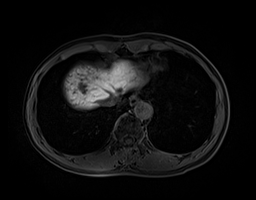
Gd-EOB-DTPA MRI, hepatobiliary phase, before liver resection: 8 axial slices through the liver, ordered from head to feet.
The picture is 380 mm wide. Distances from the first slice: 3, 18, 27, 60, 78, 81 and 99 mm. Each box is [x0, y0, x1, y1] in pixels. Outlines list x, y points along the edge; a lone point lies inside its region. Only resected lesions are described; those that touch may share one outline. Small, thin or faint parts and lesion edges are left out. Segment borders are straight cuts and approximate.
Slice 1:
Seen here: segments II, IV, VII and VIII. Focal liver lesion at [78, 82, 86, 93], located in segment VIII, longest diameter 19 mm here, darker than the surrounding parenchyma.
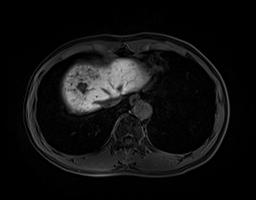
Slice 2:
Seen here: segments II, IV, VII and VIII. Focal liver lesion at [76, 82, 86, 94], lying in segment VIII, measuring 20 mm on this slice, hypointense relative to the liver.
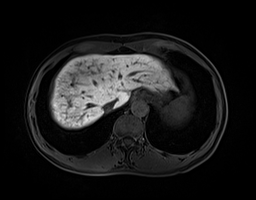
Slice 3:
Seen here: segments I, II, IV, VII and VIII.
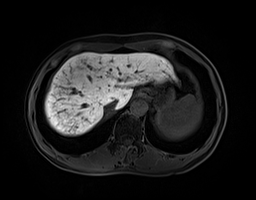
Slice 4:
Seen here: segments I, II, IV, VII and VIII.
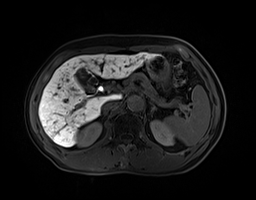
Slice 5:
Seen here: segments I, III, IV, V and VI.
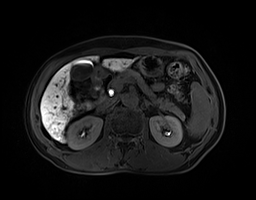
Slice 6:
Seen here: segments III, V and VI.
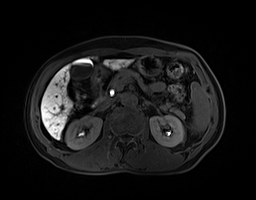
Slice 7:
Seen here: segments III, V and VI.
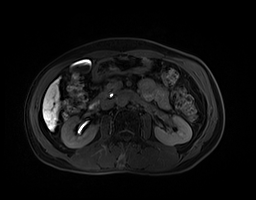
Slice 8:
Seen here: the liver.
Summary: focal liver lesion in segment VIII, up to 20 mm across; later resected. Pathology result on record: hepatic metastasis.